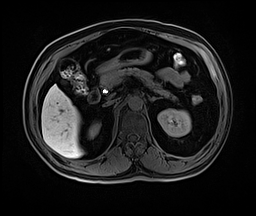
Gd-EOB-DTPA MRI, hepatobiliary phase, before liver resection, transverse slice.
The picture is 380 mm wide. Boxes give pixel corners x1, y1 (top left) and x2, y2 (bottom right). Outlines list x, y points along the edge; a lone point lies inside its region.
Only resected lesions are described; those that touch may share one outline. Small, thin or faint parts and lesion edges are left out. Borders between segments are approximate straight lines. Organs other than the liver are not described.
Segment V occupies outline 55,84 57,84 58,88 62,92 65,93 65,96 72,102 73,106 77,110 79,115 79,124 42,131 42,108 44,99 50,88. Segment VI lies at outline 78,125 79,125 79,127 76,140 78,147 82,151 76,157 68,157 55,151 44,141 42,137 42,132.
No lesion that was later resected is cut by this slice.